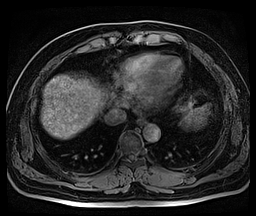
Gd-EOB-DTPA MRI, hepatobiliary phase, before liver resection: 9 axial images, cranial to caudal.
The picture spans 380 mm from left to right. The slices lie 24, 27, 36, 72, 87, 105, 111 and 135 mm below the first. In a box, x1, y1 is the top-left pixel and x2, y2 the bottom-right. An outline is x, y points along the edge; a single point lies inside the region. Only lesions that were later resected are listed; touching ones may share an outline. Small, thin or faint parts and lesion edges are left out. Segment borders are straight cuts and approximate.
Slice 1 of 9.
Shows segments IV, VII and VIII.
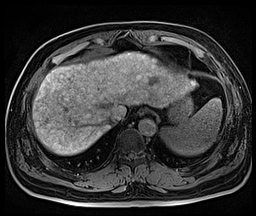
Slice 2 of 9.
Shows segments I, II, IV, VII and VIII. Liver lesion 1 at x1=149 y1=76 x2=159 y2=85, in segment II, measuring 20 mm on this slice, hypointense to the surrounding liver.
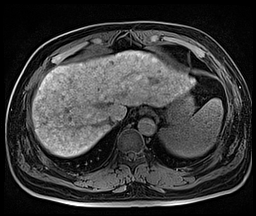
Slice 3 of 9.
Shows segments I, II, IV, VII and VIII. Liver lesion 1 at x1=148 y1=77 x2=158 y2=84, lying in segment II, measuring 17 mm on this slice, hypointense to the surrounding liver.
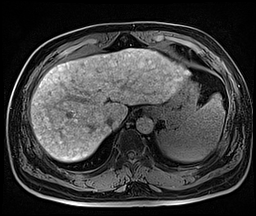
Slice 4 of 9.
Shows segments I, II, IV, VII and VIII.
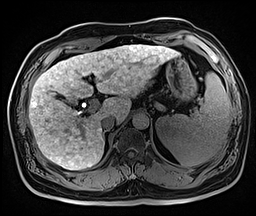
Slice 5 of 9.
Shows segments I, III, IV, V and VI.
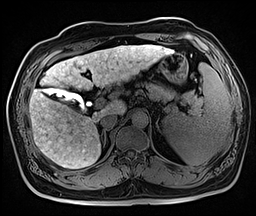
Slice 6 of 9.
Shows segments I, III, IV, V and VI.
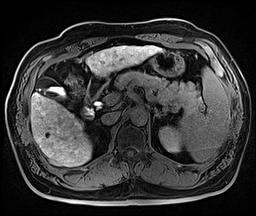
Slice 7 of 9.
Shows segments III, V and VI. Liver lesion 2 at x1=113 y1=54 x2=117 y2=58, lying in segment III, measuring 8 mm on this slice.
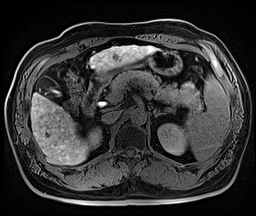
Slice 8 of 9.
Shows segments III, V and VI. Liver lesion 2 at x1=113 y1=54 x2=119 y2=59, lying in segment III, longest diameter 11 mm here, darker than the surrounding parenchyma.
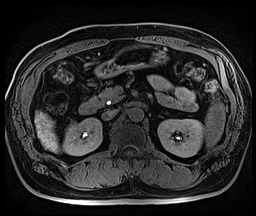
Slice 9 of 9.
Shows the liver.
Summary: liver lesion 1 in segment II, up to 20 mm across; liver lesion 2 in segment III, up to 11 mm across; later resected.